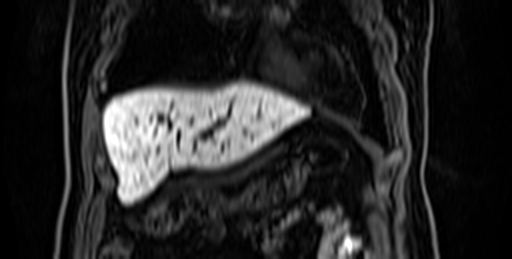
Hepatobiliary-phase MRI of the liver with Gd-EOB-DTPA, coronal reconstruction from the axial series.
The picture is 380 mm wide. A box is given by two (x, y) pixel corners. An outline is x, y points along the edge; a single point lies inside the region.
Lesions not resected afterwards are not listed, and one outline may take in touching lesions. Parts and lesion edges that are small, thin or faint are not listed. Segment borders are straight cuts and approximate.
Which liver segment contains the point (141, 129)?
Segment IV.
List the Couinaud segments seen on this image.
Segments II, III and IV.
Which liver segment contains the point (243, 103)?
Segment II.